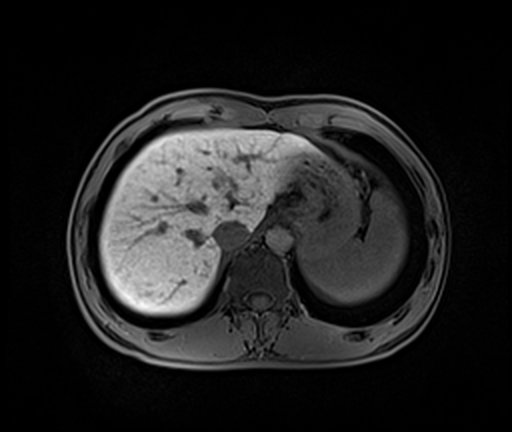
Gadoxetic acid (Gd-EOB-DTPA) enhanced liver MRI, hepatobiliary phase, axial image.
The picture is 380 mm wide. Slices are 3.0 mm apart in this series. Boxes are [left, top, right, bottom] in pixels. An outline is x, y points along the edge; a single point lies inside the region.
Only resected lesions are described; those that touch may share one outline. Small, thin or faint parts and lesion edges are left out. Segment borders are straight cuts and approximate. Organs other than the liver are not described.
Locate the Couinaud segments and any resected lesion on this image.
S1 occupies outline 236,202 259,204 265,208 261,221 251,231 237,221 222,221 222,212. S2: outline 224,130 271,130 278,134 293,134 303,138 313,149 300,153 293,160 285,185 273,194 271,201 264,207 259,203 234,199. S4 lies at outline 186,130 223,130 233,197 229,207 221,212 221,217 204,209 138,155 150,142 166,134. S7: outline 102,234 211,236 219,248 219,261 213,281 203,299 187,311 138,311 124,303 106,279 100,251. S8: outline 136,156 143,158 204,210 221,218 221,223 211,235 102,233 104,214 114,188 122,172.
No resected lesion lies on this slice.